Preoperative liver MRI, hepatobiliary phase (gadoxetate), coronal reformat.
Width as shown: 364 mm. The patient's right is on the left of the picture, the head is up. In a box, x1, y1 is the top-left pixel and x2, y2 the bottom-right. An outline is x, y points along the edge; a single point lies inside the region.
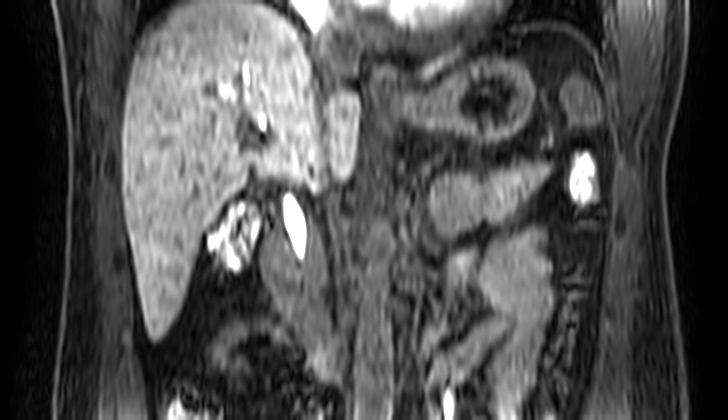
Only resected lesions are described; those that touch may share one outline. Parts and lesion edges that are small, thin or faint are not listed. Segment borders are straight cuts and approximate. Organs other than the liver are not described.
{"segment I": "outline 333,92 354,92 359,101 357,150 353,170 346,179 333,179 324,171 315,175 296,163 300,129 313,116 322,114", "segment V": "outline 124,124 231,124 239,152 274,148 278,142 274,124 303,124 297,133 291,170 259,175 251,167 243,186 223,201 215,218 203,229 183,298 167,330 156,339 146,326 124,214", "segment VIII": "outline 182,0 259,0 272,8 293,29 309,65 311,118 306,123 273,123 268,115 247,107 239,95 232,123 124,123 128,85 142,41"}
This slice passes through no resected lesion.